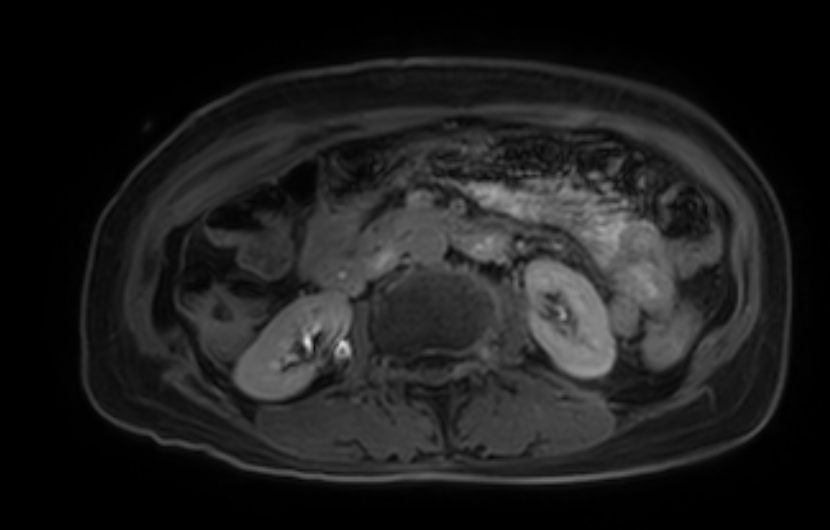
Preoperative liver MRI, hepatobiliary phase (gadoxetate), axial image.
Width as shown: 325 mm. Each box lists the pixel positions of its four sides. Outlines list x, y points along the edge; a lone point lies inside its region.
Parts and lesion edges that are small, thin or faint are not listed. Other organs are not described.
Located structures:
- Right paraspinal muscle group (erector spinae): left=256, top=407, right=429, bottom=460
- Left paraspinal muscle group (erector spinae): left=459, top=393, right=614, bottom=457